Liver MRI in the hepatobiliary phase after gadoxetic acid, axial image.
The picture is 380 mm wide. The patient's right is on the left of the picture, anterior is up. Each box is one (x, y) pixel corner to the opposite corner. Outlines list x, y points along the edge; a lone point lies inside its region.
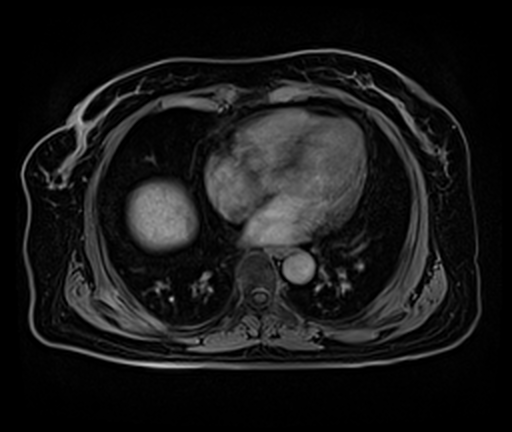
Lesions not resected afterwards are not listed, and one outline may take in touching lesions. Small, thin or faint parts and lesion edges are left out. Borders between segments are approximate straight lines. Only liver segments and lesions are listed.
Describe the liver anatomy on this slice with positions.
S4: (168, 194). S8 is seen at (158, 226).